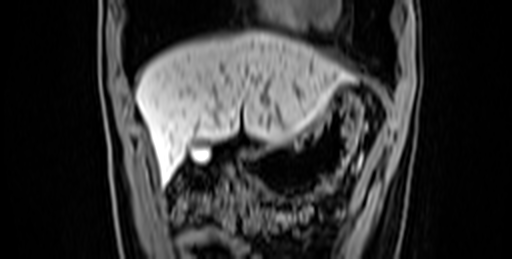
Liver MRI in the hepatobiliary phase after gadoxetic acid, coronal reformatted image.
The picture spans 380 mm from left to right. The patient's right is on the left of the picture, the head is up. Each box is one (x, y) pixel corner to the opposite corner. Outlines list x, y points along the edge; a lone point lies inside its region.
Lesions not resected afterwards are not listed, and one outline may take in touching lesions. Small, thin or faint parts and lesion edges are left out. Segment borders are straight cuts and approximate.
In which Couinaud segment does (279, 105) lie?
Segment III.
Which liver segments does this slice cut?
Segments II, III, IV, V and VIII.
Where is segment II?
Outline 247,32 276,32 278,36 302,40 323,57 329,57 331,61 347,69 347,72 252,72 246,47.